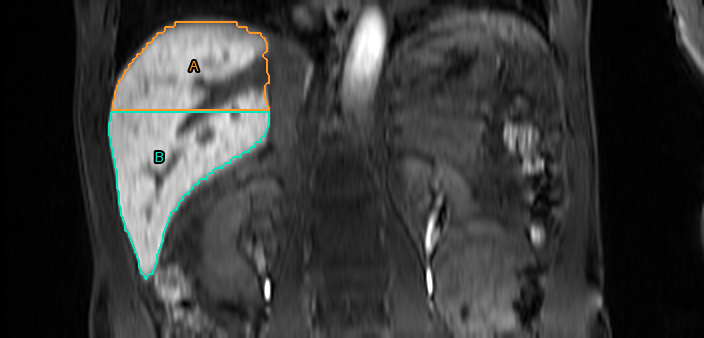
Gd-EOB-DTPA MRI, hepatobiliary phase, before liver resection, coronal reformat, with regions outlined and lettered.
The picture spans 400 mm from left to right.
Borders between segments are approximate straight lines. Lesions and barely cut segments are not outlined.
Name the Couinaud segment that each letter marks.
A: segment 7
B: segment 6